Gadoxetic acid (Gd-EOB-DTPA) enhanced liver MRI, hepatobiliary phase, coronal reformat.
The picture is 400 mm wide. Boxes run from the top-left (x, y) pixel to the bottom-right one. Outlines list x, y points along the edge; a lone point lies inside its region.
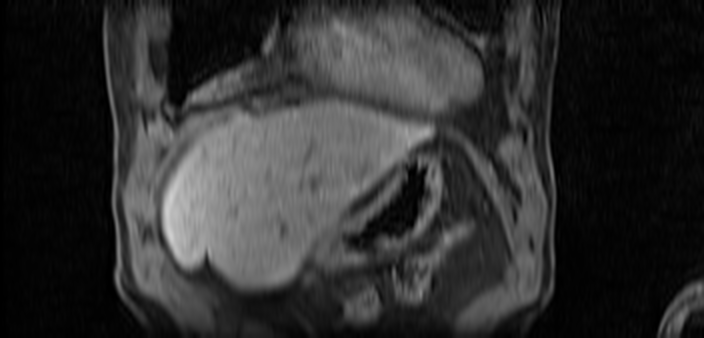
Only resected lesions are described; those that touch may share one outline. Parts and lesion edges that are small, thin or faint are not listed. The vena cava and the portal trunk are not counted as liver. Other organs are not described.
The liver lies at outline 311,100 368,106 394,121 434,121 437,130 428,142 418,142 399,157 394,168 377,175 377,183 321,233 323,241 307,249 290,279 269,289 236,289 208,252 196,268 181,268 166,241 162,196 190,151 194,122 217,121 237,111 261,115 275,106 298,111.
This slice passes through no resected lesion.